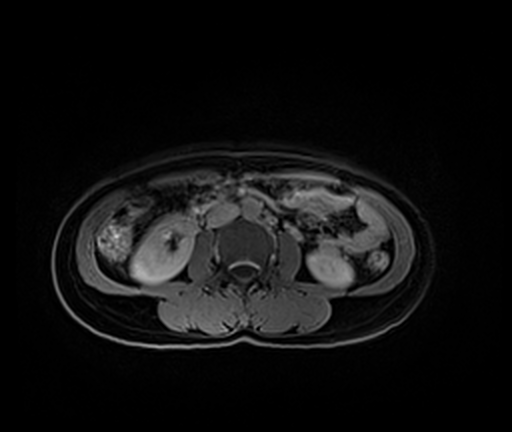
Gd-EOB-DTPA MRI, hepatobiliary phase, before liver resection, transverse slice.
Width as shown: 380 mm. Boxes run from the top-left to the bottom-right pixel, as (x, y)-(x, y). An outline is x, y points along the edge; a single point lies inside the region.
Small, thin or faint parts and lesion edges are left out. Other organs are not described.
Right back muscle group (paraspinal): (158, 286)-(241, 333). The left back muscle group (paraspinal) lies at (250, 294)-(331, 331).